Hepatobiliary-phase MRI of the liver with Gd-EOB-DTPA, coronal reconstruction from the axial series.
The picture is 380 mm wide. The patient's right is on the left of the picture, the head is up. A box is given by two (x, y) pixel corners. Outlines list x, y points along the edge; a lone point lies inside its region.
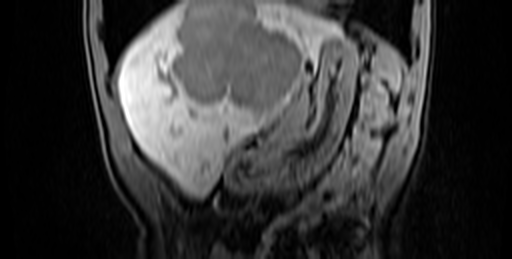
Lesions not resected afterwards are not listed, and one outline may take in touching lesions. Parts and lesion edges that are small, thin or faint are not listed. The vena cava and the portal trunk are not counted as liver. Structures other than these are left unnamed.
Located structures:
- Liver: outline (180, 0) (285, 0) (297, 8) (310, 8) (316, 16) (332, 20) (339, 29) (337, 35) (329, 35) (321, 41) (317, 59) (310, 60) (307, 65) (307, 79) (297, 82) (279, 112) (225, 150) (213, 184) (201, 197) (186, 193) (166, 169) (140, 148) (126, 120) (118, 87) (122, 61) (130, 45)
- Spleen: outline (380, 45) (387, 45) (389, 49) (395, 49) (401, 61) (399, 67) (403, 74) (401, 78) (403, 83) (398, 92) (388, 87) (388, 82) (384, 76) (372, 75) (370, 61) (374, 59) (374, 53) (380, 51)
- Focal liver lesion: outline (188, 0) (253, 0) (264, 28) (282, 28) (287, 39) (295, 41) (303, 61) (301, 75) (277, 108) (240, 112) (228, 100) (194, 104) (188, 99) (174, 71) (174, 61) (184, 55) (176, 29) (184, 19); measuring 104 mm on this slice; hypointense relative to the liver